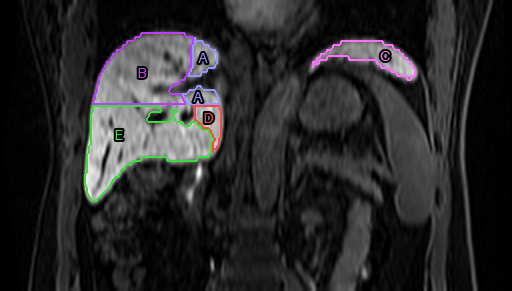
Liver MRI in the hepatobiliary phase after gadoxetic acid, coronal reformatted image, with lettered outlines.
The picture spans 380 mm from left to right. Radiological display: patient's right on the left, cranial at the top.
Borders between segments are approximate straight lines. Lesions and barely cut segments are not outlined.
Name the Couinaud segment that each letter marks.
A: Couinaud segment VII
B: Couinaud segment VIII
C: Couinaud segment II
D: Couinaud segment VI
E: Couinaud segment V